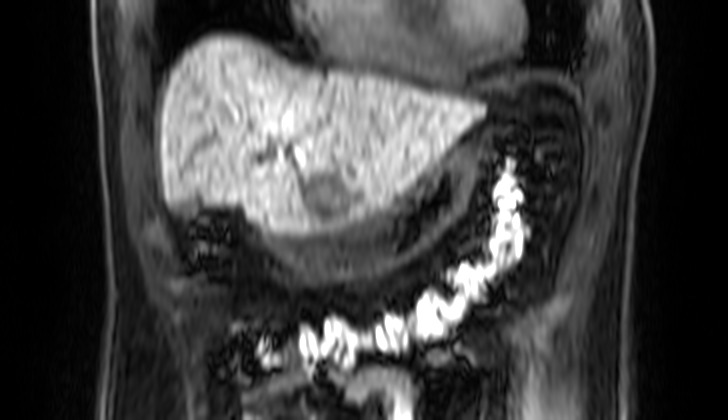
Gd-EOB-DTPA MRI, hepatobiliary phase, before liver resection, coronal reformat.
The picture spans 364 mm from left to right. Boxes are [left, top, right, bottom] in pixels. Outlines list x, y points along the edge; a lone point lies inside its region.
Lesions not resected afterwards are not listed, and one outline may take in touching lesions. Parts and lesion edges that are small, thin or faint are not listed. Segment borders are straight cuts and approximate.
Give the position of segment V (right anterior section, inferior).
Outline 164,124 175,133 173,138 169,141 175,146 171,149 167,157 169,161 167,169 169,174 165,181 166,187 164,187 162,178 162,137 164,134.
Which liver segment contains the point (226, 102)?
Segment IV (left medial section).
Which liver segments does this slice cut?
Segments II, III, IV and V.
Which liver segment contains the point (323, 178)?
Segment III (left lateral section, inferior).
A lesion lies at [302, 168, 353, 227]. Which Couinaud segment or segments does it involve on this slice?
Segment III.